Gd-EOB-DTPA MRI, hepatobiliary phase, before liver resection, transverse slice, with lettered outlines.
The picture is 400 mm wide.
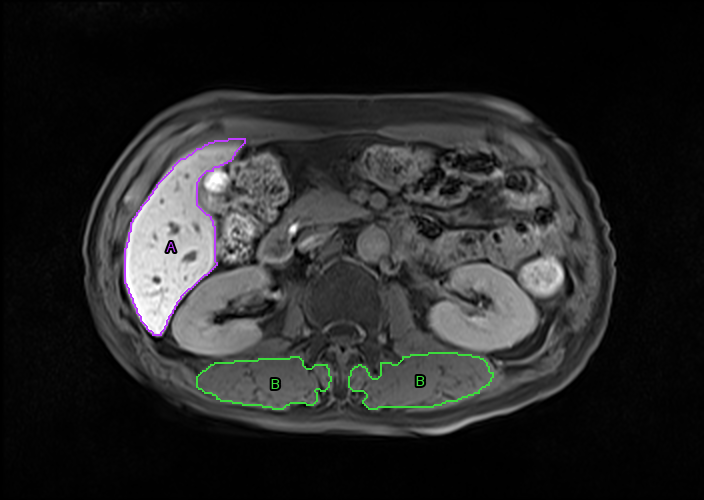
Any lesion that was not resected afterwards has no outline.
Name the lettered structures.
A: liver
B: back muscle group (paraspinal)